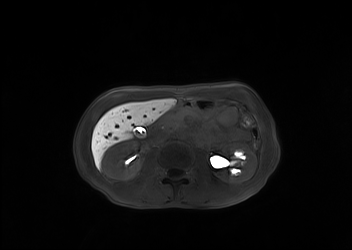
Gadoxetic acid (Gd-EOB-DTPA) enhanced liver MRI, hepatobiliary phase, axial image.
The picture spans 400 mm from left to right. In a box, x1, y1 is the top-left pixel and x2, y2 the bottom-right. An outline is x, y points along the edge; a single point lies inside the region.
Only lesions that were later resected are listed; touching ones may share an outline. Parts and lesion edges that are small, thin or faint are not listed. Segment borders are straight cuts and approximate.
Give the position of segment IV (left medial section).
Outline 160,98 174,98 176,101 171,108 152,123 147,125 139,125 136,123 131,104.
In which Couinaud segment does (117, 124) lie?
Segment V (right anterior section, inferior).
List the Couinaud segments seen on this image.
Segments IV, V and VI.